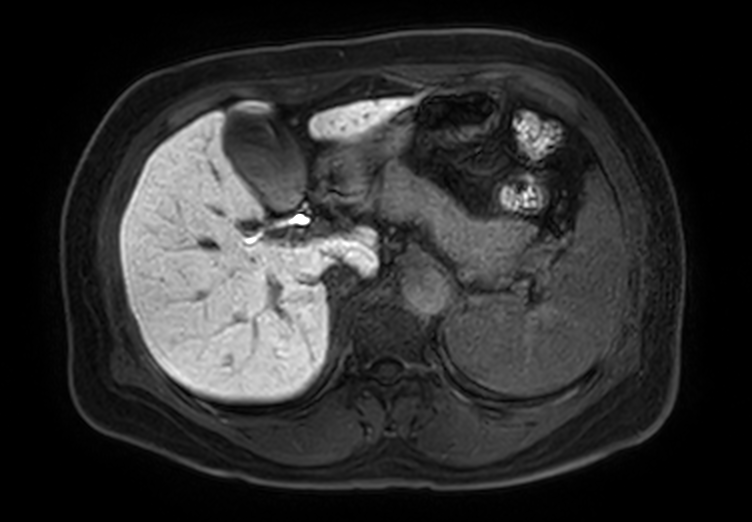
Liver MRI in the hepatobiliary phase after gadoxetic acid, axial slice.
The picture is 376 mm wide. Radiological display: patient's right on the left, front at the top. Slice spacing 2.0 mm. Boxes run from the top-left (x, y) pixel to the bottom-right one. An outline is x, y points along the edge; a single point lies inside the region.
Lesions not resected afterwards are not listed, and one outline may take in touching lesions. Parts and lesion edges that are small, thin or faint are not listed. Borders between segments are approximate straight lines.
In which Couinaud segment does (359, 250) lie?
Couinaud segment I.
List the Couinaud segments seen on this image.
Couinaud segments I, III, V and VI.